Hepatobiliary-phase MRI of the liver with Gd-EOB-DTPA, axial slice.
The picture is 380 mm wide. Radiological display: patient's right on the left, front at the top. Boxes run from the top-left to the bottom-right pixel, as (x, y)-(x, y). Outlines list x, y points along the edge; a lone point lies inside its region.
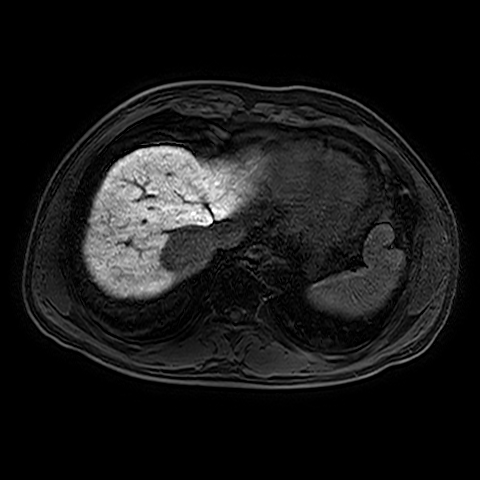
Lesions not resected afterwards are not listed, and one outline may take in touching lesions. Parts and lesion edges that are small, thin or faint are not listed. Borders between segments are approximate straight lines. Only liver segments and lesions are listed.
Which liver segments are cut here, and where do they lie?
Segment II: outline (252, 156) (259, 159) (260, 167) (250, 195) (231, 212) (220, 217) (216, 216) (212, 211) (204, 163) (222, 165) (240, 163). Segment IV is seen at outline (161, 146) (183, 149) (203, 163) (211, 210) (207, 202) (204, 202) (203, 206) (209, 212) (211, 219) (127, 157) (141, 149). Segment VII is seen at outline (204, 229) (208, 229) (212, 236) (213, 251) (209, 261) (155, 293) (144, 296) (113, 294) (96, 280) (91, 271) (87, 252). Segment VIII occupies outline (126, 157) (209, 219) (210, 221) (204, 225) (207, 228) (86, 252) (87, 244) (91, 239) (90, 219) (96, 196) (110, 170). Liver lesion: outline (185, 229) (200, 229) (208, 235) (213, 248) (211, 257) (208, 262) (184, 272) (169, 273) (161, 268) (158, 260) (160, 253) (173, 234), located in segment VII, longest diameter 46 mm here, hypointense to the surrounding liver.